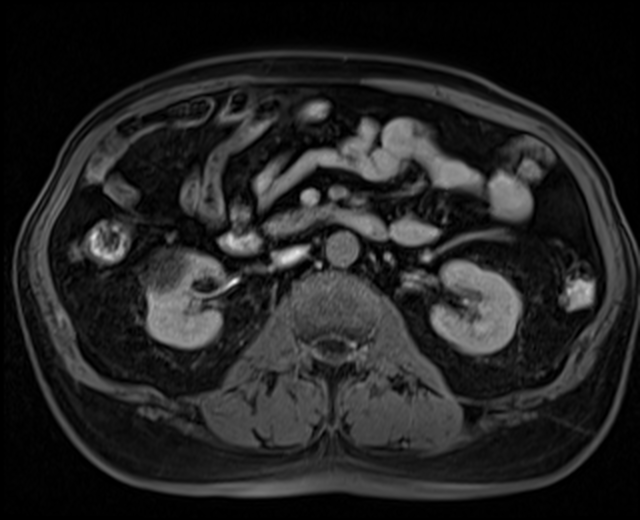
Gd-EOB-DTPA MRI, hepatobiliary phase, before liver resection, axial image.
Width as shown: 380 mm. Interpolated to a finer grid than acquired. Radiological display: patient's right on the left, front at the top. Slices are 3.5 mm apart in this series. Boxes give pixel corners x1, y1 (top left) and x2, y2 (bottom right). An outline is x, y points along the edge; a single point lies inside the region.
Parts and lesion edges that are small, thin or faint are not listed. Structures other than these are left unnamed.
{"right paraspinal muscle group (erector spinae)": "outline 286,376 311,380 321,392 325,413 313,424 309,441 282,445 266,441 260,435 259,445 236,443 224,439 206,423 202,402 210,396 235,392 244,384 256,382 271,390 276,380", "left paraspinal muscle group (erector spinae)": "outline 372,374 387,380 402,396 433,396 453,404 461,414 455,437 445,447 429,451 410,447 405,439 395,437 379,445 356,441 352,437 352,424 342,415 340,392 346,384 365,382"}